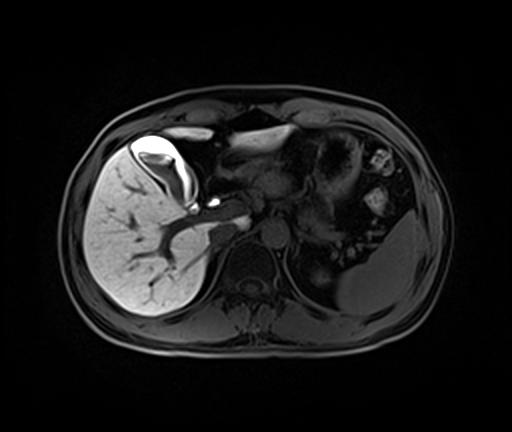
Gadoxetic acid (Gd-EOB-DTPA) enhanced liver MRI, hepatobiliary phase, transverse slice.
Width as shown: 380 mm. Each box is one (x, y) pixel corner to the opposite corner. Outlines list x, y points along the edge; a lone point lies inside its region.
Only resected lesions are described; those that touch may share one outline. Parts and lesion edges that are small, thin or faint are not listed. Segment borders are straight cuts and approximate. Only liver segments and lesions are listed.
Segment I (caudate lobe) lies at outline 236,216 247,216 248,218 251,218 251,229 249,231 242,231 240,226 237,223 234,223 234,218. Segment III (left lateral section, inferior): outline 284,124 295,124 295,127 285,136 277,149 232,149 230,147 230,134 232,132 265,130 272,126 283,126. Segment IV (left medial section) lies at outline 166,128 209,128 215,133 212,133 209,139 188,137 187,135 166,135 164,133. Segment V (right anterior section, inferior) is seen at outline 126,144 129,144 129,153 135,163 155,180 159,193 185,208 185,217 172,219 163,228 163,235 86,231 86,218 96,184 110,158 and outline 214,220 217,220 219,225 216,225 213,229 208,229 207,237 176,237 174,235 182,230 187,230 196,224 201,224 202,222 213,222. Segment VI (right posterior section, inferior) lies at outline 84,232 161,236 159,253 164,258 170,255 174,236 207,238 203,252 203,281 197,295 179,307 162,311 157,315 134,313 120,307 92,277 92,270 84,255.
This slice passes through no resected lesion.